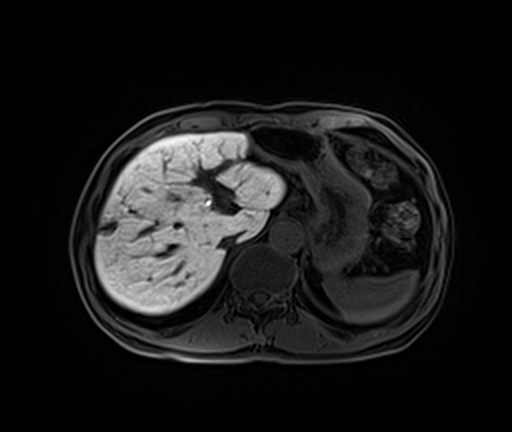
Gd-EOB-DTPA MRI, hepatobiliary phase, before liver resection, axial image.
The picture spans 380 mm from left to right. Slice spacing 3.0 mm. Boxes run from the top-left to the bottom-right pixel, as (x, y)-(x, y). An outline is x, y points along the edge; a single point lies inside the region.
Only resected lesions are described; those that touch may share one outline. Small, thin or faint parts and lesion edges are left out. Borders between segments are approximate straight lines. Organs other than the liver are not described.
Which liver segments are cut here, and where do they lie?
Segment I (caudate lobe): (247, 222). Segment III (left lateral section, inferior) lies at (255, 187). Segment IV (left medial section) is seen at (171, 165). Segment VII (right posterior section, superior) lies at (153, 281). Segment VIII (right anterior section, superior) is seen at (137, 216). Liver lesion 1: (98, 216)-(119, 237), located in segment VIII, 19 mm across on this slice, darker than the surrounding parenchyma. Liver lesion 2 lies at (166, 190)-(181, 201), lying in segment VIII, partly also segment IV, longest diameter 12 mm here, hypointense to the surrounding liver.